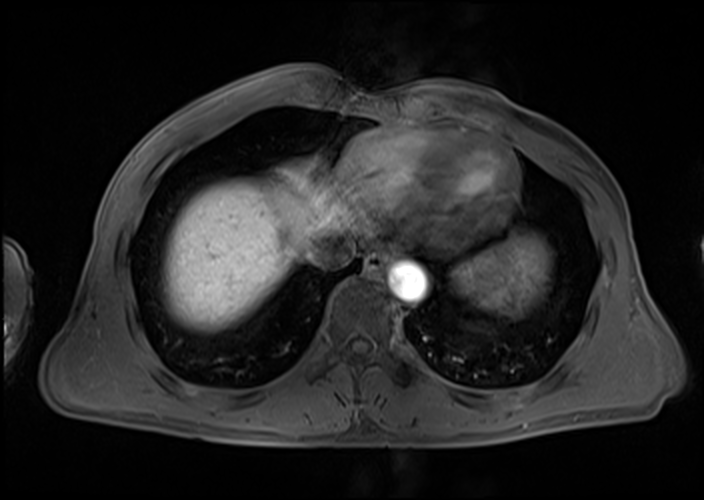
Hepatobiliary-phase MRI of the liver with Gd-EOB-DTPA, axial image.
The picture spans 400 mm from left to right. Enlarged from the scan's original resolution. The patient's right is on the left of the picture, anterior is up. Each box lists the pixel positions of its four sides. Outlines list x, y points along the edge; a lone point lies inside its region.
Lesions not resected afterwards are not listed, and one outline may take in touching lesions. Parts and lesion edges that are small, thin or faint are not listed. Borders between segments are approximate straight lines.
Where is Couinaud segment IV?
Outline (264, 180) (303, 184) (321, 192) (339, 216) (337, 227) (333, 231) (296, 233) (228, 185).
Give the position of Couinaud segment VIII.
Outline (216, 184) (231, 186) (295, 232) (285, 250) (283, 265) (170, 287) (164, 277) (170, 228) (198, 192).
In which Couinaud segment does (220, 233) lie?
Couinaud segment VIII.
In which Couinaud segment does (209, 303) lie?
Couinaud segment VII.
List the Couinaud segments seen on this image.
Couinaud segments IV, VII and VIII.
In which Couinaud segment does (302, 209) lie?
Couinaud segment IV.